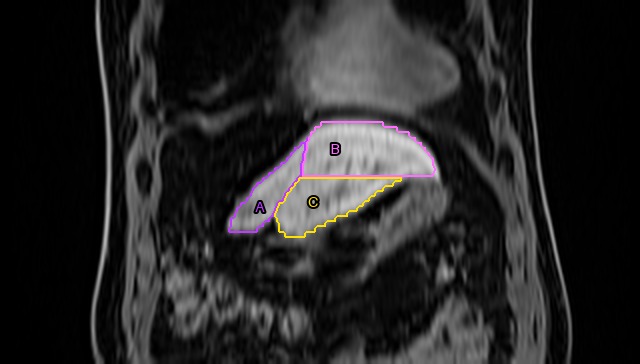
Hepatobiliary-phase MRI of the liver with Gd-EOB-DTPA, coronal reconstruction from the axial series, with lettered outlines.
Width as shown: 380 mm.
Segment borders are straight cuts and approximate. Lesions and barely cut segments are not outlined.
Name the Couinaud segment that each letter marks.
A: segment IV (left medial section)
B: segment II (left lateral section, superior)
C: segment III (left lateral section, inferior)